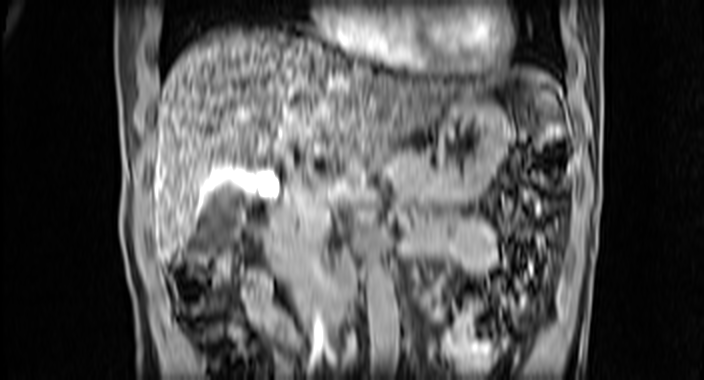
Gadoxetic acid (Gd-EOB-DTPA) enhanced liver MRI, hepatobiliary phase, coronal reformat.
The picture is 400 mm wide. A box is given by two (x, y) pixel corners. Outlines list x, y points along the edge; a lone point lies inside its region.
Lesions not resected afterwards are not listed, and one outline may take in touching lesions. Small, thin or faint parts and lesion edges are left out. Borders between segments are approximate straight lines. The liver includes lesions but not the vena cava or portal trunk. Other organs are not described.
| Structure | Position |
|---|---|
| liver | outline (219, 26) (264, 26) (285, 42) (350, 53) (375, 69) (374, 78) (361, 80) (363, 90) (438, 90) (439, 104) (425, 106) (432, 126) (397, 128) (396, 152) (347, 152) (320, 163) (285, 152) (272, 168) (211, 168) (201, 180) (191, 230) (164, 267) (154, 230) (156, 117) (172, 64) |
No resected lesion lies on this slice.